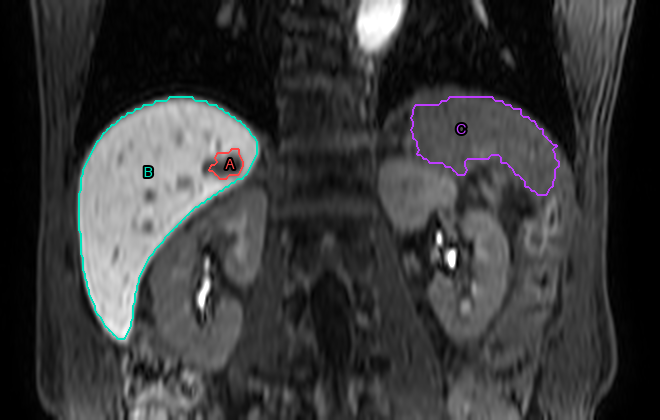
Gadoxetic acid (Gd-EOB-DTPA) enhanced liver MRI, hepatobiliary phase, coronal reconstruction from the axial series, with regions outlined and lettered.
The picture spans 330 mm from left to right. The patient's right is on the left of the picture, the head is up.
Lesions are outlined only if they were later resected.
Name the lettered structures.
A: focal liver lesion (later resected)
B: liver
C: spleen